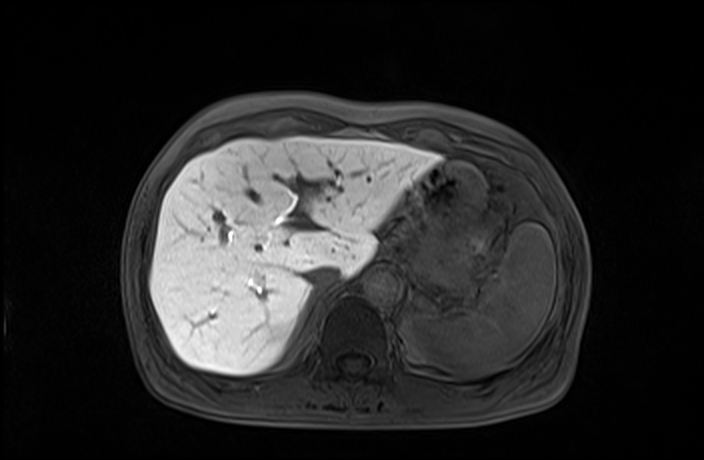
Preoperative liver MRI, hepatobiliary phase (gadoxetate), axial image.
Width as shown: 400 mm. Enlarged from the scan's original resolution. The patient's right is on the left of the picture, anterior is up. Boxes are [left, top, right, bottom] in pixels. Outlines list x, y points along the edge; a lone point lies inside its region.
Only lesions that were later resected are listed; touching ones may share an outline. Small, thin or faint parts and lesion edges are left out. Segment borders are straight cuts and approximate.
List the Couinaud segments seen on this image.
Segments I, III, IV, VII and VIII.
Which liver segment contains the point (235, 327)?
Segment VII.
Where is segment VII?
Outline 150,278 305,278 311,291 277,361 259,373 228,377 198,371 174,351 154,305.